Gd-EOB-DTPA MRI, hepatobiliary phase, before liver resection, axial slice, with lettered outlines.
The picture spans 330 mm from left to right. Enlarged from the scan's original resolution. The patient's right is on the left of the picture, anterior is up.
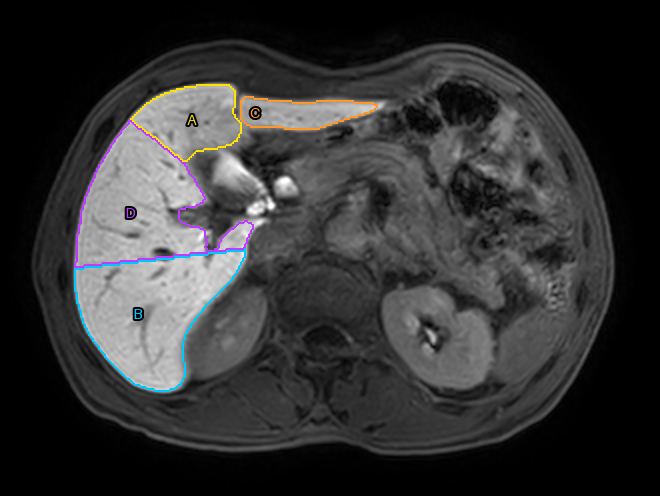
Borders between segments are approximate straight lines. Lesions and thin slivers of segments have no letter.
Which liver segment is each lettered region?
A: S4
B: S6
C: S3
D: S5